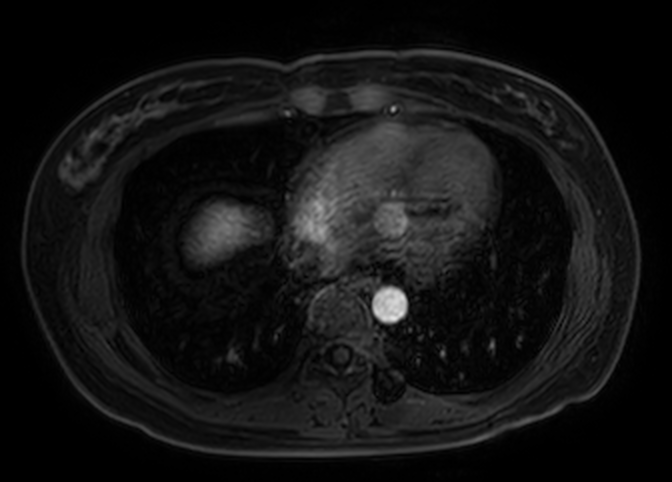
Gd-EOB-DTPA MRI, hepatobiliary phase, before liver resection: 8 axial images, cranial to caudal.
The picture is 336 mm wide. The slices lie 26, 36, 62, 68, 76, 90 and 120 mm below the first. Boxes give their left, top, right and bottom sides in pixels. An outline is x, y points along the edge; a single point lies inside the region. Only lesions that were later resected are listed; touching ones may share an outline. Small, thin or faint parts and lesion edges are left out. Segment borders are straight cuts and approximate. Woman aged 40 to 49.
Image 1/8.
Cuts Couinaud segments IV and VIII.
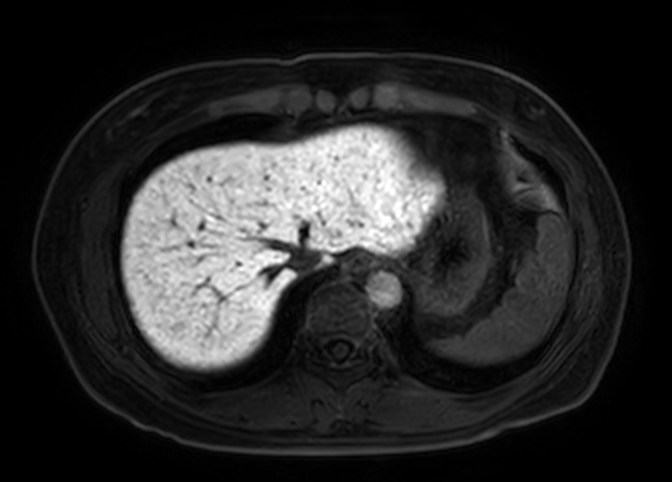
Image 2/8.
Cuts Couinaud segments II, IV, VII and VIII.
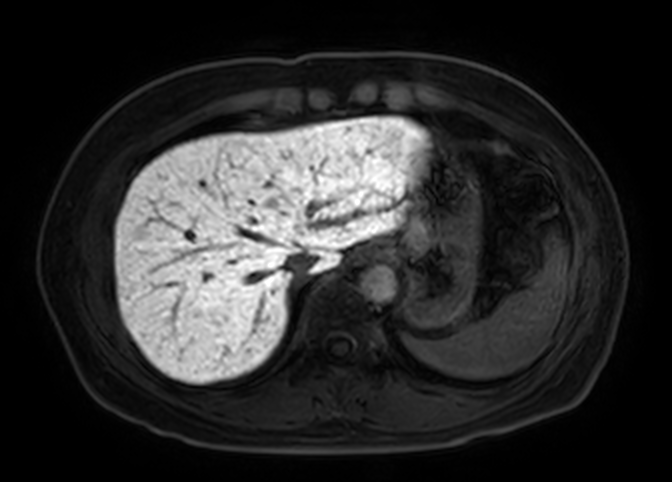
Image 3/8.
Cuts Couinaud segments I, II, IV, VII and VIII.
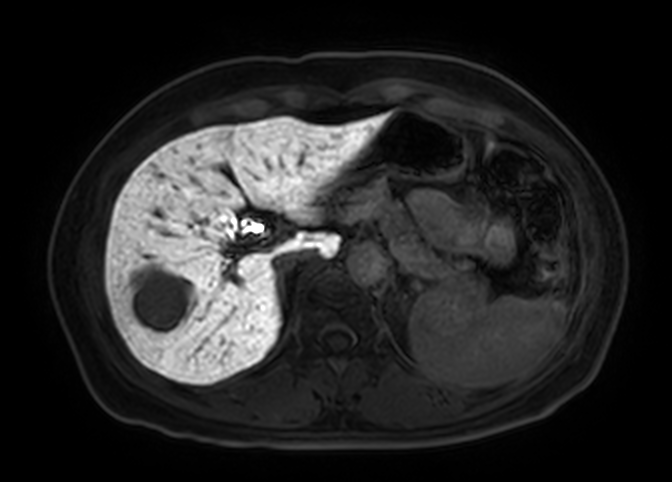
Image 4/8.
Cuts Couinaud segments I, III, IV, V and VI. Liver lesion at left=132, top=264, right=195, bottom=331, lying in Couinaud segments V and VI, measuring 36 mm on this slice, darker than the surrounding parenchyma.
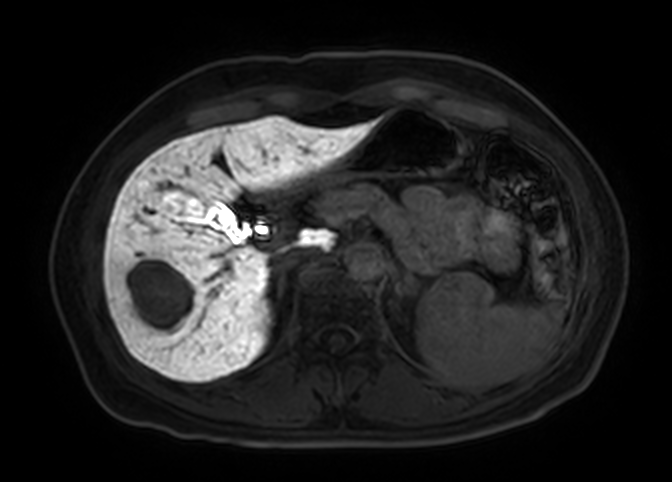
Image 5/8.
Cuts Couinaud segments I, III, IV, V and VI. Liver lesion at left=124, top=258, right=195, bottom=331, located in Couinaud segment VI, partly also Couinaud segment V, 41 mm across on this slice, hypointense relative to the liver.
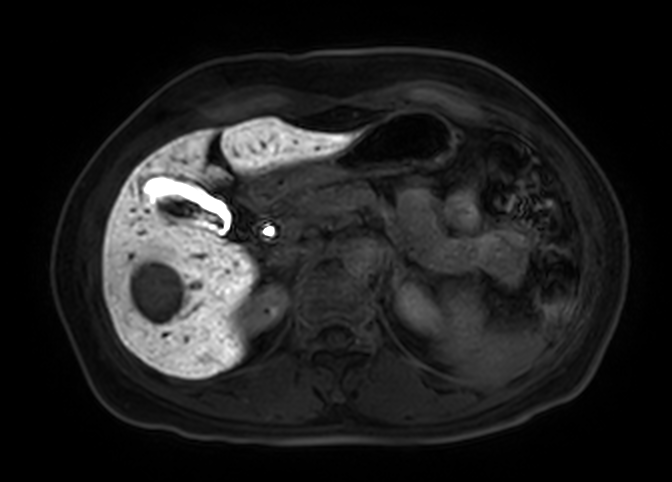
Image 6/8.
Cuts Couinaud segments III, IV, V and VI. Liver lesion at left=130, top=260, right=185, bottom=323, located in Couinaud segment VI, extending into Couinaud segment V, longest diameter 33 mm here, darker than the surrounding parenchyma.
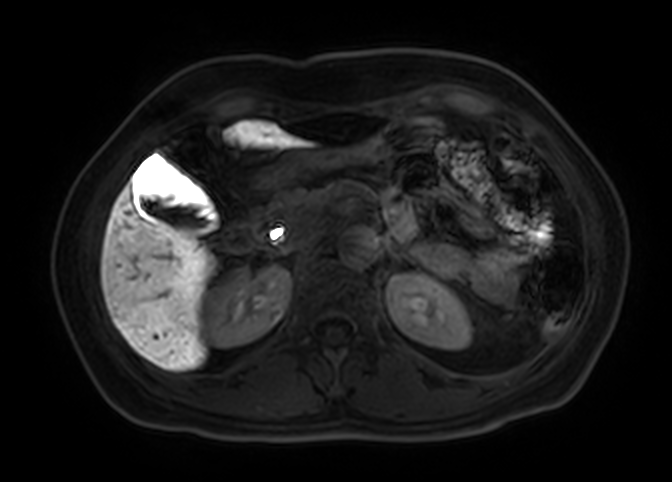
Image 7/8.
Cuts Couinaud segments III, V and VI.
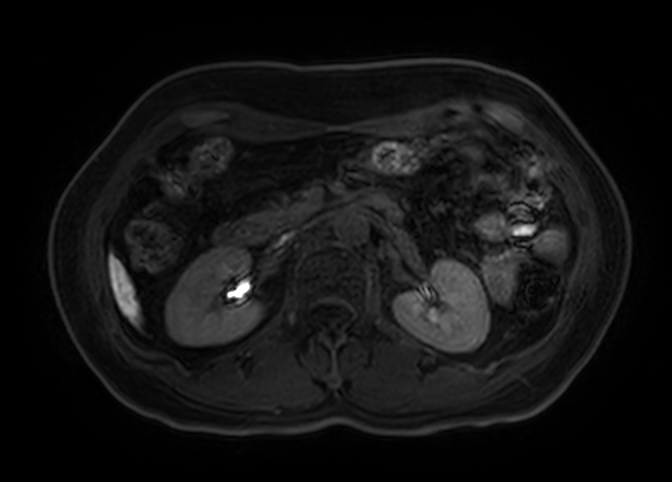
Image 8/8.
Cuts Couinaud segment VI.
Overall: liver lesion in Couinaud segment VI with extension into Couinaud segment V, up to 41 mm across; later resected. Histology of the resected specimen: hepatocellular carcinoma. Non-tumoral liver on pathology: hepatitis.